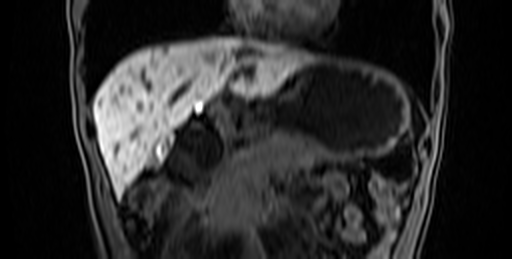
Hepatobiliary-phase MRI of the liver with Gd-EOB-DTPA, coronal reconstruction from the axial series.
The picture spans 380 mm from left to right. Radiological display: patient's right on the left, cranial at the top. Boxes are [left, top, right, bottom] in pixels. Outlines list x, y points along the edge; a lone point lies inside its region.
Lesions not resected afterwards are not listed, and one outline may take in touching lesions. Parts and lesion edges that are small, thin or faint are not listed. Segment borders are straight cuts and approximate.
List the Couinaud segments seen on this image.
Segments II, III, IV, V and VIII.
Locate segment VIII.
[92, 40, 187, 113].
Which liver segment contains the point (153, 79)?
Segment VIII.
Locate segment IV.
Outline 201,36 211,37 209,47 205,49 205,87 207,89 221,89 221,91 215,92 208,100 199,100 197,104 191,104 186,112 188,41 199,40.
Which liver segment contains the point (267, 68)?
Segment II.